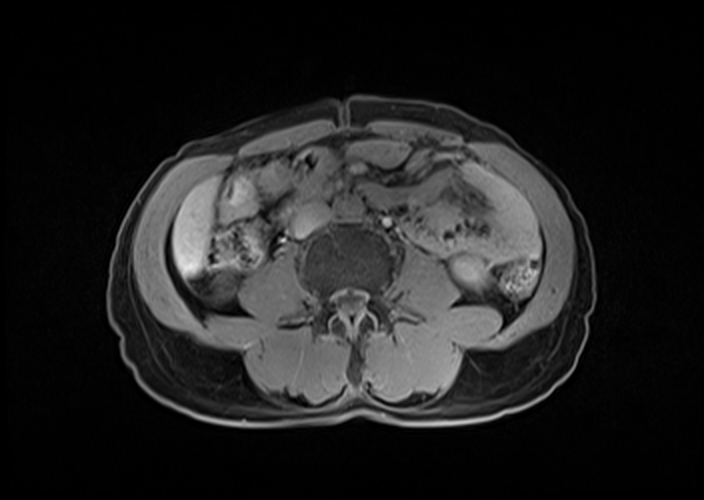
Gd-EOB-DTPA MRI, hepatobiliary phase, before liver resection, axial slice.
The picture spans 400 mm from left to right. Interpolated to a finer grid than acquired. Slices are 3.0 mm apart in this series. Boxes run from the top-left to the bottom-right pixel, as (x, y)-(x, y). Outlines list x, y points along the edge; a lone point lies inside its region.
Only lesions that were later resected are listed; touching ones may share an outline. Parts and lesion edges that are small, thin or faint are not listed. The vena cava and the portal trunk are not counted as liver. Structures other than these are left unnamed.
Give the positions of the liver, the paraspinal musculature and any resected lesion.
Liver: outline (208, 180) (217, 182) (217, 185) (213, 196) (213, 225) (207, 259) (193, 275) (180, 275) (172, 251) (172, 230) (176, 212) (192, 188). The right paraspinal musculature is seen at outline (302, 326) (309, 326) (312, 338) (329, 334) (345, 352) (343, 381) (339, 389) (319, 401) (312, 401) (303, 393) (290, 393) (285, 387) (268, 389) (260, 385) (246, 367) (246, 354) (252, 346) (268, 336). Left paraspinal musculature: outline (396, 322) (421, 324) (457, 350) (457, 369) (447, 385) (431, 393) (410, 391) (403, 397) (384, 397) (378, 393) (366, 375) (368, 336) (372, 332) (393, 334).
No resected lesion lies on this slice.